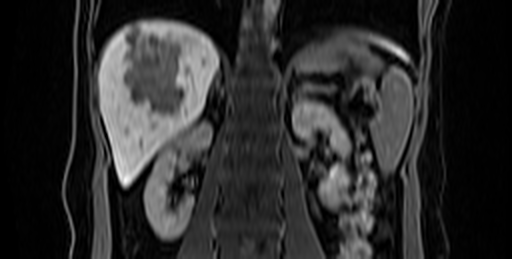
Gd-EOB-DTPA MRI, hepatobiliary phase, before liver resection, coronal reconstruction from the axial series.
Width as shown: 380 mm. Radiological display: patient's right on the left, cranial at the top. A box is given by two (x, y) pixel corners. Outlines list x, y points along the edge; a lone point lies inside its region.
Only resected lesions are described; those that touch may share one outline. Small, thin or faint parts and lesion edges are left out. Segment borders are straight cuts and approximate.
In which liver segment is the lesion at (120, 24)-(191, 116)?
Segments VI and VII.
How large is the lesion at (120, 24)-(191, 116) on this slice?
About 77 mm.
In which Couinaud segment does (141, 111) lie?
Segment VI.
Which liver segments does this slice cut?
Segments VI and VII.
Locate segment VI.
(98, 73)-(213, 185).